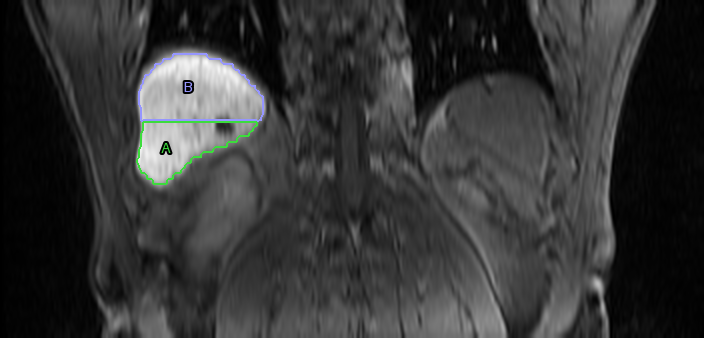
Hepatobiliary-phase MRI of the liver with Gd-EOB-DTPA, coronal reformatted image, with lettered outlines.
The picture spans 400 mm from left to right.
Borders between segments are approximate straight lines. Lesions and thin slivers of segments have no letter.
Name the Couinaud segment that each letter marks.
A: S6
B: S7